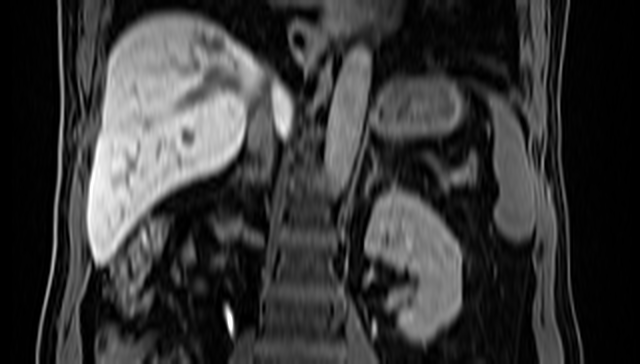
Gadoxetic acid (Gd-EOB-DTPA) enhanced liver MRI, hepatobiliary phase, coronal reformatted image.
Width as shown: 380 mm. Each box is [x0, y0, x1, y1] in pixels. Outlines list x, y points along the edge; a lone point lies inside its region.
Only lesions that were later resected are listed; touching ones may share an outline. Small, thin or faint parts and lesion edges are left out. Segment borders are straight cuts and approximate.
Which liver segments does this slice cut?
Couinaud segments I, VI, VII and VIII.
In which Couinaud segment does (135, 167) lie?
Couinaud segment VI.
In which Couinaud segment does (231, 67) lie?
Couinaud segment VII.
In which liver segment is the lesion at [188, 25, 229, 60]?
Couinaud segment VII.
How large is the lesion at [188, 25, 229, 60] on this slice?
About 26 mm.
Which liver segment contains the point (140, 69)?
Couinaud segment VIII.